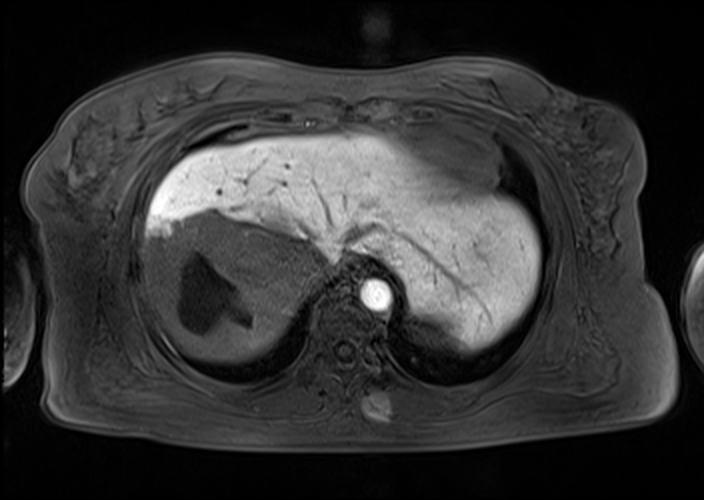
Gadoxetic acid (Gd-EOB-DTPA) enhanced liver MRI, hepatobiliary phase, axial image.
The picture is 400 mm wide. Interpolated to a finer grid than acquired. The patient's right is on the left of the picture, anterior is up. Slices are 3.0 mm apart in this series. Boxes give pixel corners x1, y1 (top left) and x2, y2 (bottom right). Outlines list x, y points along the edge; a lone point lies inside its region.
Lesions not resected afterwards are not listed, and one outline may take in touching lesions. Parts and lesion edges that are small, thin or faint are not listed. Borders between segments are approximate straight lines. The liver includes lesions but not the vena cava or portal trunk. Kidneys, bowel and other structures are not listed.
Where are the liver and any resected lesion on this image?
The liver is seen at outline 318,132 357,132 393,146 438,204 488,196 515,204 537,240 525,309 497,337 470,345 445,319 416,313 400,274 352,249 349,235 335,261 308,235 301,249 311,266 309,291 269,343 239,357 206,357 172,341 144,303 138,273 146,212 162,178 202,148. The lesion occupies outline 216,212 238,224 293,240 311,266 309,291 297,300 291,321 263,347 231,355 190,353 172,341 158,327 144,303 138,273 138,256 150,236 194,214, lying in segment VII, 97 mm across on this slice, darker than the surrounding parenchyma.